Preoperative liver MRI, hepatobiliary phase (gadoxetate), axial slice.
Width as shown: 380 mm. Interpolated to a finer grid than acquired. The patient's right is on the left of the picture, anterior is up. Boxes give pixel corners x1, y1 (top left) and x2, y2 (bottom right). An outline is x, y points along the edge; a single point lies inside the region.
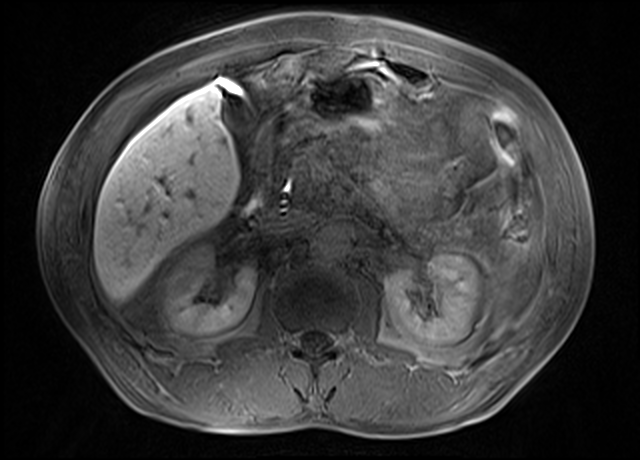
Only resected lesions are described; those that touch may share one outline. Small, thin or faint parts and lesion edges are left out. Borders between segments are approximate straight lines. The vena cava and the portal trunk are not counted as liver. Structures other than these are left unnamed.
The liver occupies x1=94 y1=86 x2=237 y2=299. The spleen is seen at outline 538,240 539,275 541,276 539,278 539,285 533,294 533,299 523,310 523,313 514,317 510,311 510,292 522,279 528,265 528,258 534,253. The right paraspinal muscle group (erector spinae) lies at x1=174 y1=356 x2=309 y2=419. The left paraspinal muscle group (erector spinae) occupies x1=322 y1=360 x2=453 y2=423.
This slice passes through no resected lesion.